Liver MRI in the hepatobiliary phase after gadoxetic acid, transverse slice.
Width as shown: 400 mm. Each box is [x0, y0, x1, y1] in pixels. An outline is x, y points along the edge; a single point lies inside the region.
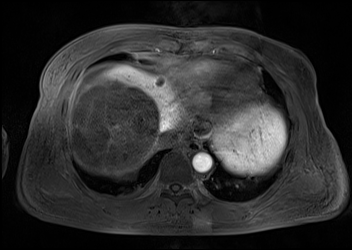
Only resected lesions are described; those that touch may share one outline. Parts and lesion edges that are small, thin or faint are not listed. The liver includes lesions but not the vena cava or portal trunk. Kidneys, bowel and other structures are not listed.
The liver is seen at [68, 64, 183, 175] and [213, 107, 285, 175]. Liver lesion: [71, 78, 160, 173], measuring 114 mm on this slice, darker than the surrounding parenchyma.